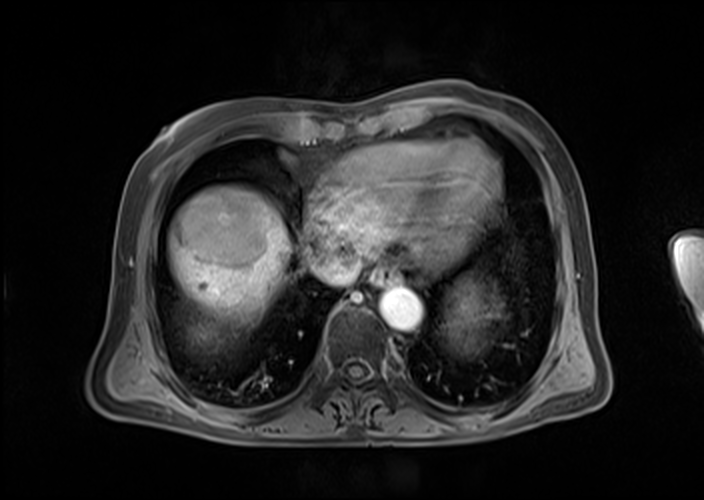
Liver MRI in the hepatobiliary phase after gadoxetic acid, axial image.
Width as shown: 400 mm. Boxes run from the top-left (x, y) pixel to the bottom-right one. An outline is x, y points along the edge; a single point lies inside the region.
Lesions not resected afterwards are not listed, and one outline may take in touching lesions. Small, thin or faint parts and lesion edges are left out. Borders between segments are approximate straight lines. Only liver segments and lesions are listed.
Segment 4 lies at outline 216,190 239,190 257,196 275,214 281,226 283,237 260,225 257,221 246,217 243,213 232,209 221,199 210,195 210,192. Segment 7 is seen at outline 266,292 271,293 263,309 249,321 228,319 215,326 215,335 198,335 198,328 206,323 206,308. Segment 8 lies at outline 202,194 221,200 232,210 281,236 283,259 271,291 204,309 193,295 182,289 170,255 170,230 182,204. The focal liver lesion occupies (182, 194) to (269, 269), lying in segment 8, extending into segment 4, 53 mm across on this slice.